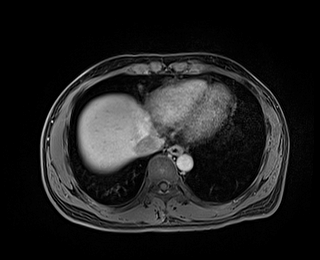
Hepatobiliary-phase MRI of the liver with Gd-EOB-DTPA, axial slice.
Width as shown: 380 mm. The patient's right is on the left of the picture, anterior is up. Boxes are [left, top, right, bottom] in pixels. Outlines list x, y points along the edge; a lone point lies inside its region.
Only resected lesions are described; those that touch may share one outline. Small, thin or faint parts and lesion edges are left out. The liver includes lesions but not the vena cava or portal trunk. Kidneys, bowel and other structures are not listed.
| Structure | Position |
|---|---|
| liver | outline 109,93 124,93 131,96 140,108 149,116 150,131 135,144 135,156 131,160 129,160 115,170 104,172 93,170 86,164 79,147 78,121 81,112 89,102 99,96 |